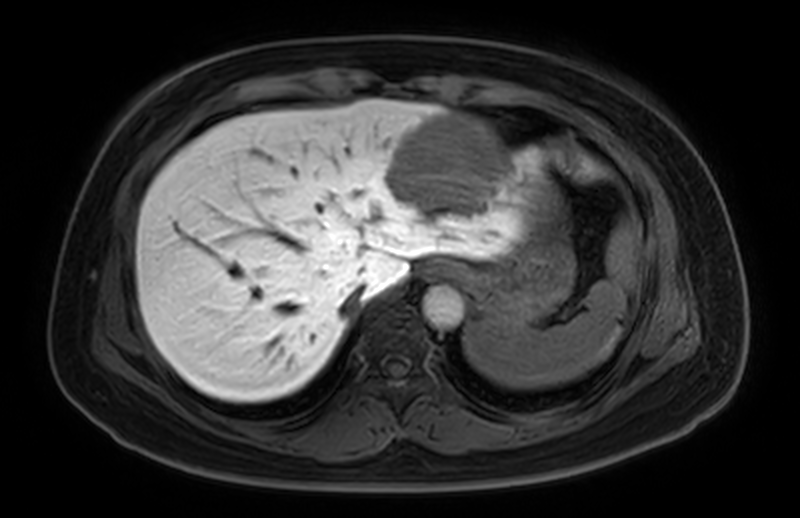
Gadoxetic acid (Gd-EOB-DTPA) enhanced liver MRI, hepatobiliary phase, transverse slice.
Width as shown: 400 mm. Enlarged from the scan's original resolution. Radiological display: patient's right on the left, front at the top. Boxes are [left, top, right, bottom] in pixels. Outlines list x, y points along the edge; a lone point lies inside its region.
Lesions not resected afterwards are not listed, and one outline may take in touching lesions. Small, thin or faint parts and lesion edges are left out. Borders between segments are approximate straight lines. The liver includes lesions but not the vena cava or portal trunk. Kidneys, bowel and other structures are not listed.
Located structures:
- Liver: outline 370,98 473,114 495,126 514,154 535,146 539,177 519,237 489,257 410,257 409,271 365,303 364,286 356,285 337,308 343,329 329,357 287,393 240,401 198,389 156,347 140,309 136,236 152,182 182,148 226,120 278,110 333,110
- Spleen: outline 620,216 633,226 635,283 625,288 627,307 617,318 621,335 597,361 545,385 526,385 498,379 468,357 468,324 494,336 519,336 561,328 581,316 592,286 608,279 604,248
- Hepatic lesion: outline 438,114 473,114 481,118 501,132 515,154 521,175 497,194 497,199 487,206 485,217 462,219 448,213 433,223 424,223 386,183 386,170 394,161 394,148 404,132 418,120; located in segment II; longest diameter 68 mm here; hypointense relative to the liver